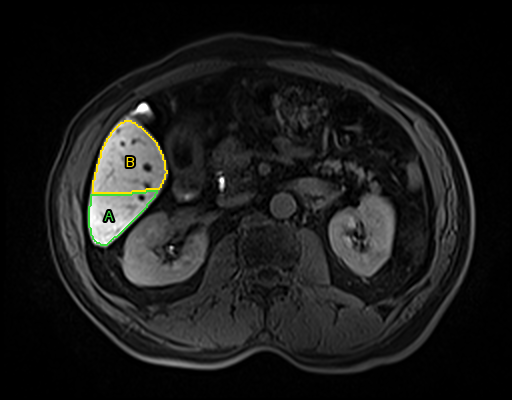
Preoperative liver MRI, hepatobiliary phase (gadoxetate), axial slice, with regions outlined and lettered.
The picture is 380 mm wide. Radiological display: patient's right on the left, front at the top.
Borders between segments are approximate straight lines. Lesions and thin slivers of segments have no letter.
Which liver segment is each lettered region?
A: segment VI
B: segment V